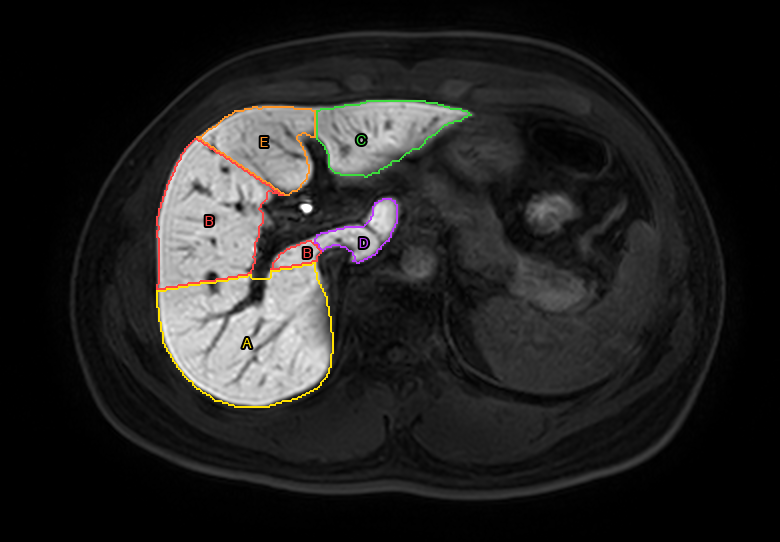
Liver MRI in the hepatobiliary phase after gadoxetic acid, axial image, with regions outlined and lettered.
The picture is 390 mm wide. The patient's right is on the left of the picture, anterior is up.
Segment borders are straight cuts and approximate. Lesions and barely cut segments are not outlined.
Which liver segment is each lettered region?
A: segment VI
B: segment V
C: segment III
D: segment I
E: segment IV